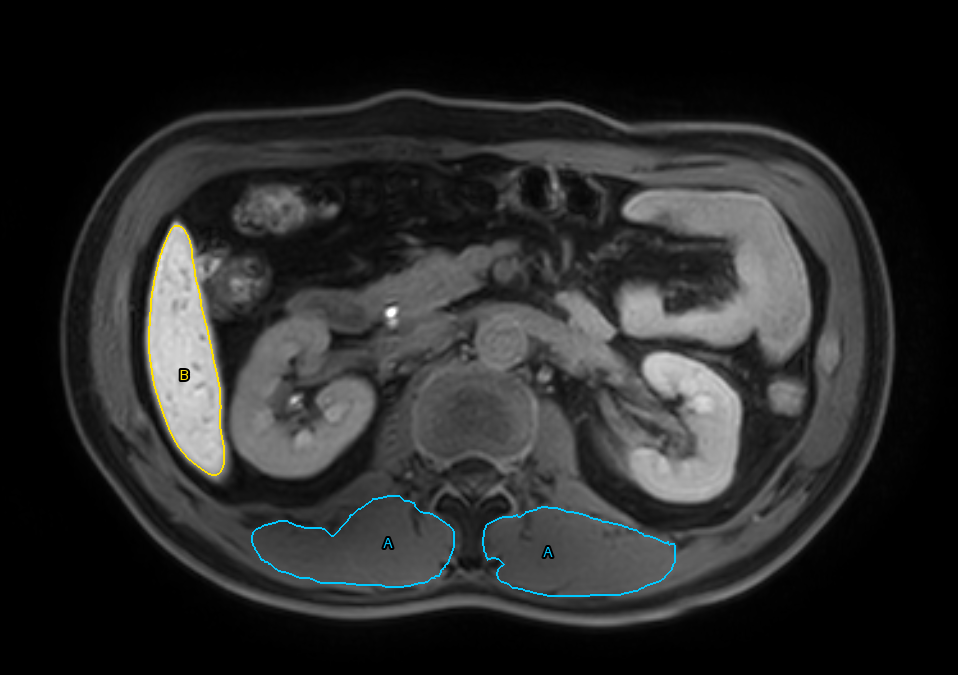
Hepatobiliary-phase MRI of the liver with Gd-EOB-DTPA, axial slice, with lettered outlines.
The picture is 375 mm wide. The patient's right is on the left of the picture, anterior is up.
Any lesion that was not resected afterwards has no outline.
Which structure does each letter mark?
A: back muscle group (paraspinal)
B: liver